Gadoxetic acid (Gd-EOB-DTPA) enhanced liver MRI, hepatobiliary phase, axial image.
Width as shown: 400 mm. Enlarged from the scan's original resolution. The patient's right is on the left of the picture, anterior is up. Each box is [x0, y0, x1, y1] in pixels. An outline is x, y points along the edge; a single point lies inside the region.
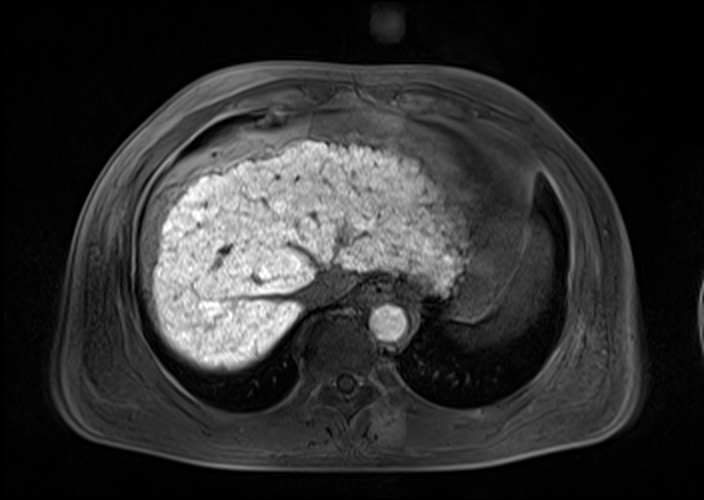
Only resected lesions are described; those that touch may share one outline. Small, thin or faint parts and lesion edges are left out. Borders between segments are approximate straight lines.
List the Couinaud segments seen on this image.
Segments II, IV, VII and VIII.
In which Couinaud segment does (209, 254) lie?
Segment VIII.
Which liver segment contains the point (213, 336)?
Segment VII.
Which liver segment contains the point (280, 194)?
Segment IV.